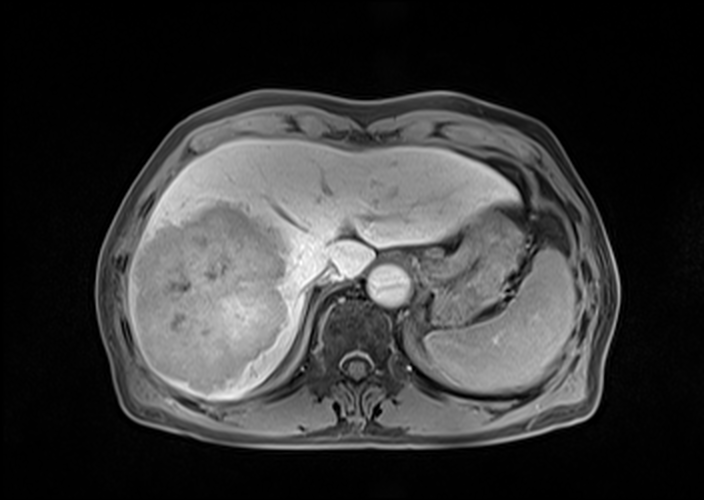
Gd-EOB-DTPA MRI, hepatobiliary phase, before liver resection, transverse slice.
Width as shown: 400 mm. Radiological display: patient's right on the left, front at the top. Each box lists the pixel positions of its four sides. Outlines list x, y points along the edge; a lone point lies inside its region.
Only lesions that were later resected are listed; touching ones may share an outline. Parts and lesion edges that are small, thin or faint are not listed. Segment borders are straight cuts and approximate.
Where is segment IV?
Outline (238, 140) (299, 140) (355, 154) (351, 227) (331, 243) (322, 245) (214, 153) (216, 148).
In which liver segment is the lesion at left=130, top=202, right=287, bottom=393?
Segments VII and VIII.
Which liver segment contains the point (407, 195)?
Segment II.
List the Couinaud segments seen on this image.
Segments I, II, IV, VII and VIII.
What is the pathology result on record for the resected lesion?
Hepatocellular carcinoma.